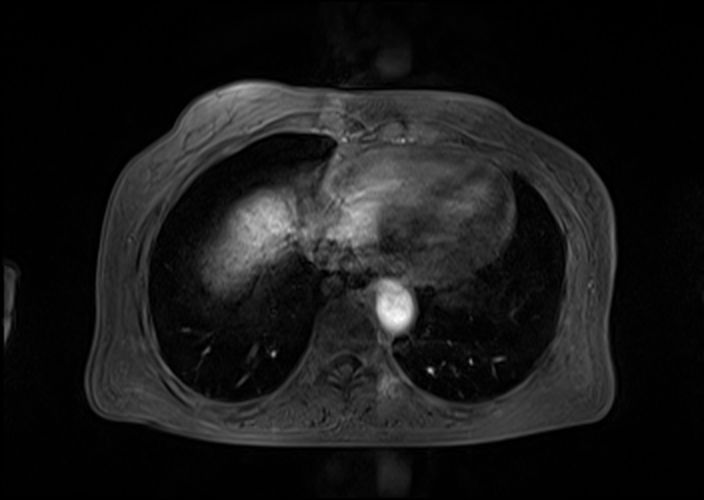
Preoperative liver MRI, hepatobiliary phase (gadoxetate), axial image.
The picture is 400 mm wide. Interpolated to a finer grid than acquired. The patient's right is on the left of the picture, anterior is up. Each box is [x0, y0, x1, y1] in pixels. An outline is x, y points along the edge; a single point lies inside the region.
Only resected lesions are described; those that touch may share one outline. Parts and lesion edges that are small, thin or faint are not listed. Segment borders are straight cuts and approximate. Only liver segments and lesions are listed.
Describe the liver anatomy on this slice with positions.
Segment 4: outline 264,194 275,194 276,196 285,198 289,202 291,211 293,212 293,219 291,220 291,223 287,219 284,219 273,207 270,207 260,197. Segment 8 is seen at outline 258,198 291,224 281,247 271,257 245,271 220,271 214,258 232,218 240,208.
No resected lesion lies on this slice.